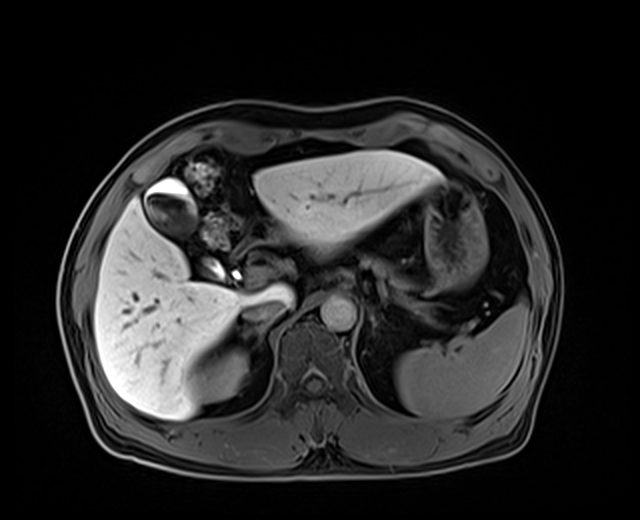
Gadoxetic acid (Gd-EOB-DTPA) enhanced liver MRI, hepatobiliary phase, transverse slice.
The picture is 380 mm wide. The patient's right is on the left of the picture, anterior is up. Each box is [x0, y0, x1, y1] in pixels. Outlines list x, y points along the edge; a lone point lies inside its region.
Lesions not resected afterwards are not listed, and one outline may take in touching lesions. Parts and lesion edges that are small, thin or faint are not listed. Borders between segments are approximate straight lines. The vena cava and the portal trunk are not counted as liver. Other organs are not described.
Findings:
- Liver: outline 136,198 147,221 183,248 191,275 198,282 241,294 248,302 270,284 287,284 293,292 291,305 275,299 259,305 250,301 237,314 233,331 207,348 195,362 189,380 197,411 181,421 162,419 126,403 102,369 94,337 94,304 106,244 116,222 and box [252, 148, 445, 253]
- Spleen: outline 516,304 525,308 517,361 509,377 485,403 459,415 422,415 400,397 394,370 408,354 415,354 420,348 444,354 457,352 464,344 475,340 478,334 493,328
This slice passes through no resected lesion.